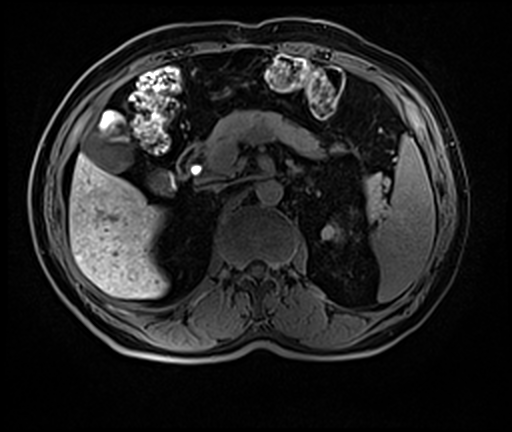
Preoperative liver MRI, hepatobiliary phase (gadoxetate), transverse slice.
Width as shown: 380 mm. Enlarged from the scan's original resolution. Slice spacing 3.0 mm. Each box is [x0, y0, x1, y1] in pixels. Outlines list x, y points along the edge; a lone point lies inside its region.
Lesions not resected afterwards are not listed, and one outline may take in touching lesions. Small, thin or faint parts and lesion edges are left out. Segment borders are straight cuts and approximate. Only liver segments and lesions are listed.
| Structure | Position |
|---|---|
| segment V | [70, 154, 159, 235] |
| segment VI | [70, 222, 165, 297] |
This slice passes through no resected lesion.